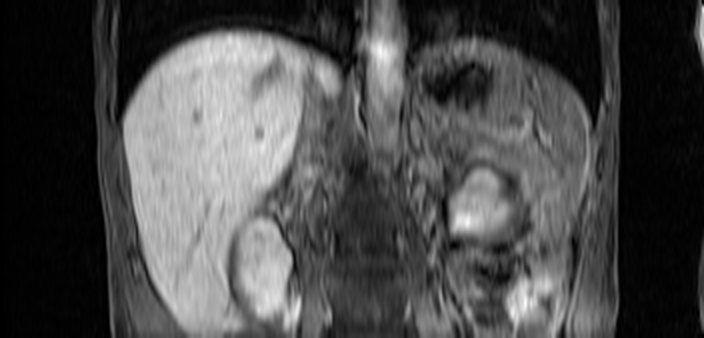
Preoperative liver MRI, hepatobiliary phase (gadoxetate), coronal reformat.
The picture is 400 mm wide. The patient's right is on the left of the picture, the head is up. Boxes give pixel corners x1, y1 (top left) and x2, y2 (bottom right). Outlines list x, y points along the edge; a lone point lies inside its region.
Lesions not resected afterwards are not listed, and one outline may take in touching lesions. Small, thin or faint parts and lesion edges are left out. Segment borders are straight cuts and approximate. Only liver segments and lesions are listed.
S1 lies at (328, 74). S5: (190, 188). S7 lies at (286, 55). S8: (216, 81).
No lesion that was later resected is cut by this slice.